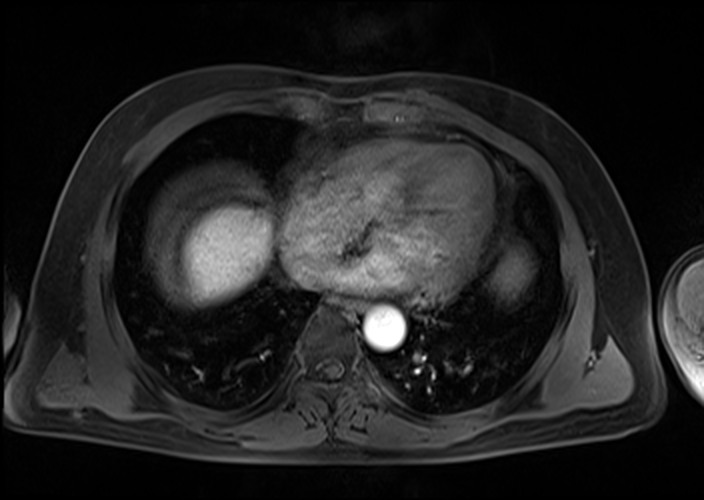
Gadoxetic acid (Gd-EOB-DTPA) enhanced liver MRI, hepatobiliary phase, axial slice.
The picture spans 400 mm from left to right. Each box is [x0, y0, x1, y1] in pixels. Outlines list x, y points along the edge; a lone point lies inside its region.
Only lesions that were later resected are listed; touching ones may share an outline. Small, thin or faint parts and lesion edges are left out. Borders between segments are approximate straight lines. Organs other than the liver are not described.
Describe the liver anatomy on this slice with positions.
Segment VIII (right anterior section, superior) lies at [184, 210, 267, 293].
This slice passes through no resected lesion.